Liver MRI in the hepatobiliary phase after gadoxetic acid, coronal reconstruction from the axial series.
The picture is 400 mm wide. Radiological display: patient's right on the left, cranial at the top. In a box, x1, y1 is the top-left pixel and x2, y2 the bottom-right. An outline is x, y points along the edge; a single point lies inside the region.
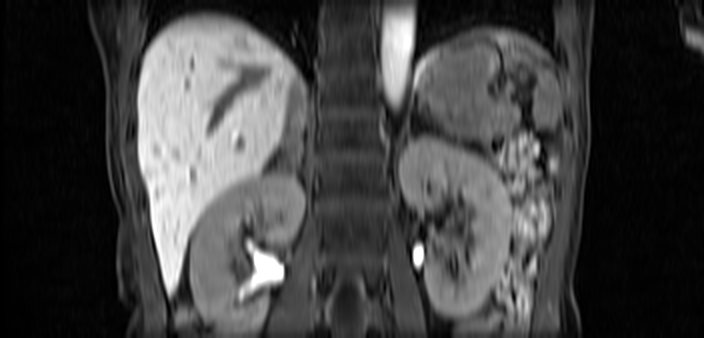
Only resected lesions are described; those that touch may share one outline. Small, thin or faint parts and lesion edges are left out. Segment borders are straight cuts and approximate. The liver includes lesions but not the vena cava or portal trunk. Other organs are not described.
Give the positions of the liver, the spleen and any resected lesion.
The liver is seen at x1=138 y1=11 x2=297 y2=289. The spleen is seen at x1=534 y1=74 x2=557 y2=120.
No lesion that was later resected is cut by this slice.